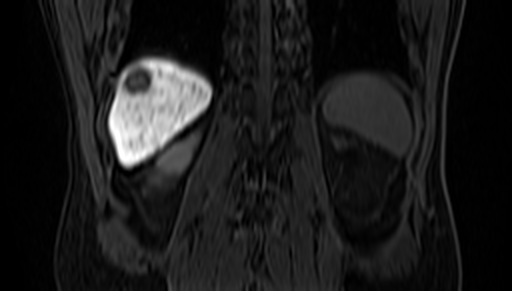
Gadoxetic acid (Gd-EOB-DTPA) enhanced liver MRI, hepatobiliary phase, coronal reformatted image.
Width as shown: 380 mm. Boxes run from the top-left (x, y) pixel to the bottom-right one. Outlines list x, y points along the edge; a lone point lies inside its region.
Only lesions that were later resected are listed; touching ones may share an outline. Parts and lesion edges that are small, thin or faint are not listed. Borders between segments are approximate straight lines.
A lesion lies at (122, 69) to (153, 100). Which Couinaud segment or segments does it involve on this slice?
Segment VI with extension into segment VII.
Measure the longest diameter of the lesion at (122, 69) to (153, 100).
About 29 mm.
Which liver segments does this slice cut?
Segments VI and VII.
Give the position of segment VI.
Outline 121,81 204,81 209,86 209,99 197,116 189,120 183,128 179,128 160,149 154,149 148,157 136,161 134,165 123,165 110,132 110,114.
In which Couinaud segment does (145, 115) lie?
Segment VI.
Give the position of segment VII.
Outline 142,61 171,61 181,69 197,73 203,80 122,80 128,69 140,65.